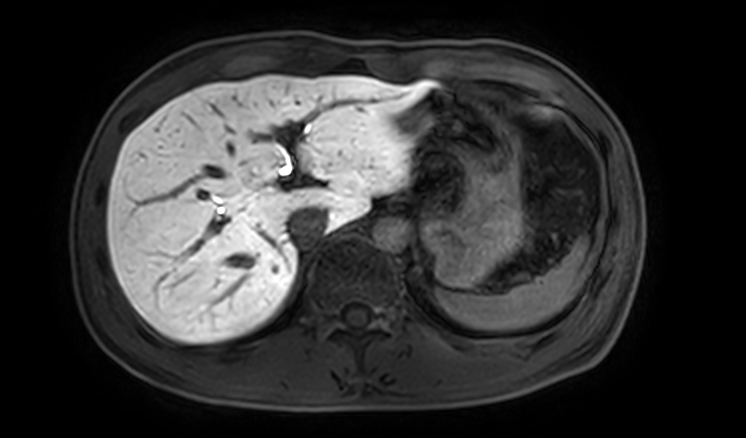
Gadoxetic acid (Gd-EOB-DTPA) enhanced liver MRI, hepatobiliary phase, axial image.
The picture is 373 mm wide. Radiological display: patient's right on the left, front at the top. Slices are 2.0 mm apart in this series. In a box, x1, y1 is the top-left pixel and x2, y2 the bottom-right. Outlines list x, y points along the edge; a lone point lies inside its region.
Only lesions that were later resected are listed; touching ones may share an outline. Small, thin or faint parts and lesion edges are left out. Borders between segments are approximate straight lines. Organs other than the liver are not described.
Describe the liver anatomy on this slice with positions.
Segment I lies at (342, 203). Segment III lies at (351, 137). Segment IV: (242, 118). Segment VII lies at (214, 302). Segment VIII is seen at (176, 202).